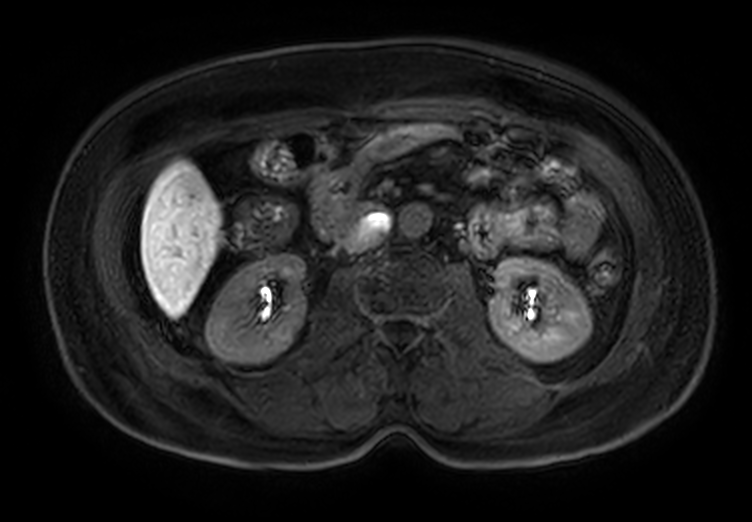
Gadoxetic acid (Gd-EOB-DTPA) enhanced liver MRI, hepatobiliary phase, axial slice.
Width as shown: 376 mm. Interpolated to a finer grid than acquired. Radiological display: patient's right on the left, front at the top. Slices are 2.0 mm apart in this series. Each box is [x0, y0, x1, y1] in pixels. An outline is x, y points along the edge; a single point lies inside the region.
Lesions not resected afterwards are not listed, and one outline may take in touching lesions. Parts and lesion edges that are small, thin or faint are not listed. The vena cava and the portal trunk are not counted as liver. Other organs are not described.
{"liver": "outline 176,164 187,164 201,174 217,204 219,225 213,255 197,291 179,315 170,315 158,303 144,269 142,222 156,182", "right back muscle group (paraspinal)": "outline 348,352 357,352 351,360 352,380 364,360 379,362 389,374 375,419 355,431 332,429 325,419 321,421 327,431 321,435 280,431 262,423 244,403 244,388 262,376 311,376", "left back muscle group (paraspinal)": "outline 444,352 486,370 523,374 541,382 549,394 543,413 507,431 479,433 476,428 498,417 495,411 459,429 448,429 426,419 410,383 410,374 416,366 437,362"}
This slice passes through no resected lesion.